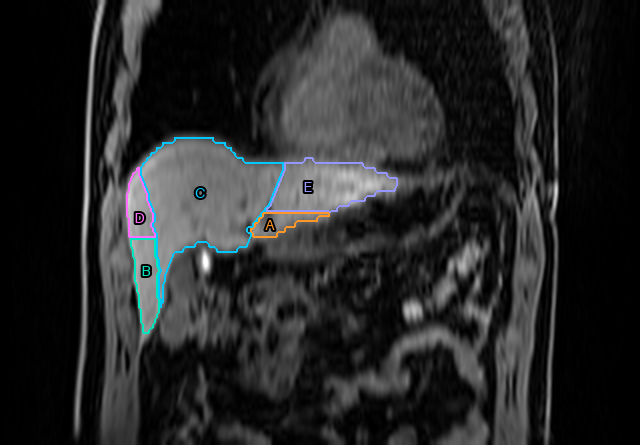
Hepatobiliary-phase MRI of the liver with Gd-EOB-DTPA, coronal reformatted image, with regions outlined and lettered.
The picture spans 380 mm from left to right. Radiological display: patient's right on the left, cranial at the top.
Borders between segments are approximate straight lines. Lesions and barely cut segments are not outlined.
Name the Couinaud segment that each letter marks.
A: segment III
B: segment V
C: segment IV
D: segment VIII
E: segment II